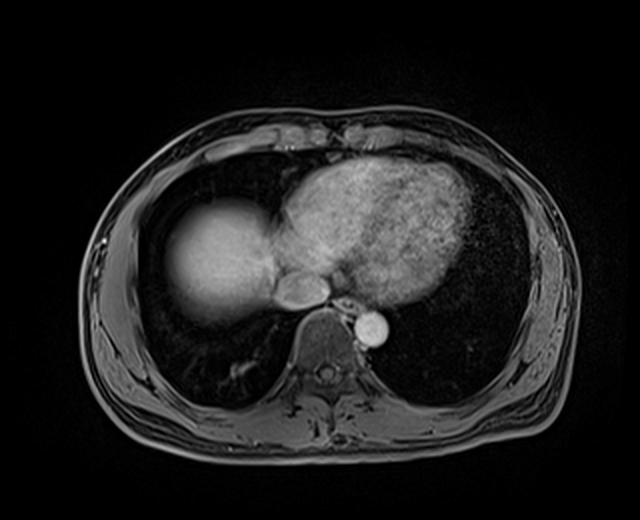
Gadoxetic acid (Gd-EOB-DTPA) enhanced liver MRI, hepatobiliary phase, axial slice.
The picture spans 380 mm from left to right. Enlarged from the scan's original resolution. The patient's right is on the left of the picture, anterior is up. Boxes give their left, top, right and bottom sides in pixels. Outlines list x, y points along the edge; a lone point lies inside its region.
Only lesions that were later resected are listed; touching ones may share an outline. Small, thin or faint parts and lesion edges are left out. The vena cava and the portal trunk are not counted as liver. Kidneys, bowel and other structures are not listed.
{"liver": "outline (216, 204) (245, 204) (255, 210) (271, 236) (277, 261) (267, 293) (243, 307) (212, 313) (200, 309) (176, 279) (174, 244) (182, 226) (192, 216)"}
This slice passes through no resected lesion.